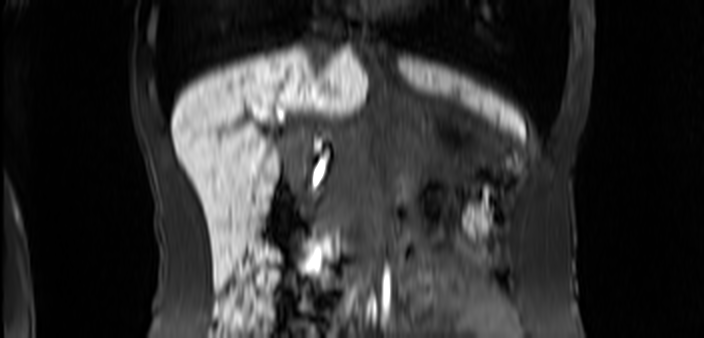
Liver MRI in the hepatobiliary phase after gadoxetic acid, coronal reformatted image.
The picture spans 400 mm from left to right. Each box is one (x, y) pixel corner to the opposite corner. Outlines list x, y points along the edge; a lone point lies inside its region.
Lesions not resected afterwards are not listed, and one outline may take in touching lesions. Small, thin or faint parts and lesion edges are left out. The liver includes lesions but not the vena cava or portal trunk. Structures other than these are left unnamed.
Findings:
- Liver: outline 329,42 350,42 353,61 365,70 369,88 359,114 341,120 279,115 267,122 279,165 271,209 231,273 217,284 206,212 172,141 176,96 219,63 282,48 307,48 311,67 324,74 and outline 401,58 426,58 429,63 446,63 449,69 474,79 477,85 487,85 497,95 504,95 523,117 523,141 505,131 496,120 490,120 488,115 477,115 462,99 429,94 426,89 411,89 398,67